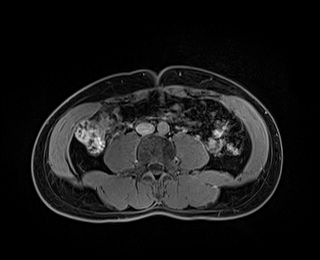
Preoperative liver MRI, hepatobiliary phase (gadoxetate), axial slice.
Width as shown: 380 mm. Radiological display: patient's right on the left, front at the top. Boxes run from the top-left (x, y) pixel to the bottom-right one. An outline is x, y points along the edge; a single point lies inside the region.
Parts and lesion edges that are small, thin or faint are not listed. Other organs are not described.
The right back muscle group (paraspinal) is seen at (98, 178) to (153, 208). The left back muscle group (paraspinal) is seen at (164, 175) to (218, 206).